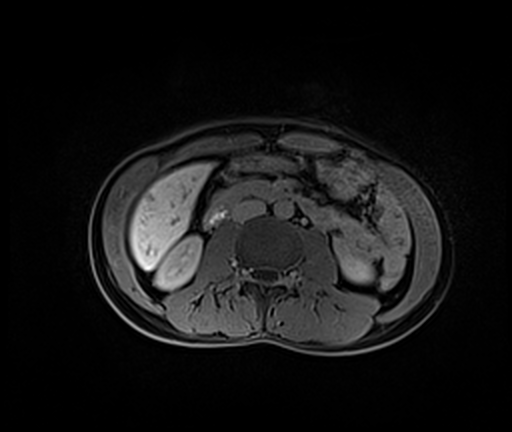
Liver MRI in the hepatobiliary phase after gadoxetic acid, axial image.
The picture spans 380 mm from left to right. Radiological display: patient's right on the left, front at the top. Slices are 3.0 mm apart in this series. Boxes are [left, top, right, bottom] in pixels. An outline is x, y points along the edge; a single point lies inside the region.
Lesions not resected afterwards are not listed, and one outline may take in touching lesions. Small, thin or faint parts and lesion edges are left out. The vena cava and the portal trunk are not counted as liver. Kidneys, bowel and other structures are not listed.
{"liver": "outline 196,164 207,164 209,171 193,200 187,227 171,242 151,269 144,269 138,263 132,249 132,224 136,210 142,198 156,182 182,168", "right back muscle group (paraspinal)": "[166, 288, 259, 335]", "left back muscle group (paraspinal)": "[272, 296, 371, 343]"}